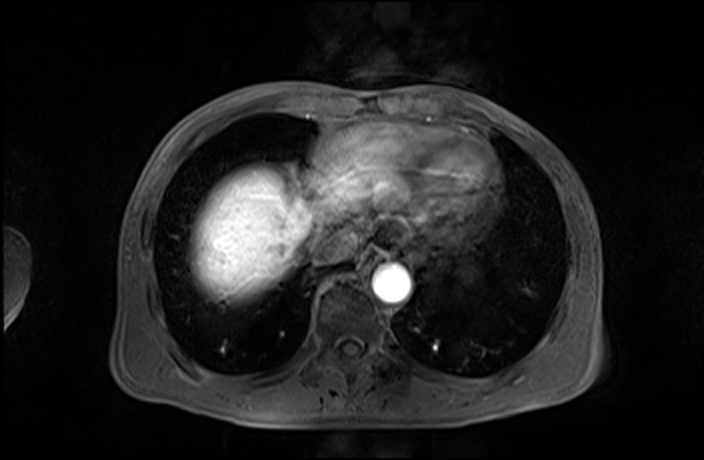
Gadoxetic acid (Gd-EOB-DTPA) enhanced liver MRI, hepatobiliary phase, axial image.
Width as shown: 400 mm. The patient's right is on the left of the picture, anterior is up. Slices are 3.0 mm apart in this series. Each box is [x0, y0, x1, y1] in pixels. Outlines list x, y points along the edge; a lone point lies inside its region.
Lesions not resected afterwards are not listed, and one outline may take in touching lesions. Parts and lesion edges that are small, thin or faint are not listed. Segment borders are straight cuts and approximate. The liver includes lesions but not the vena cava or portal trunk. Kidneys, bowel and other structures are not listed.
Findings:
- Liver: [196, 170, 309, 299]
No lesion that was later resected is cut by this slice.